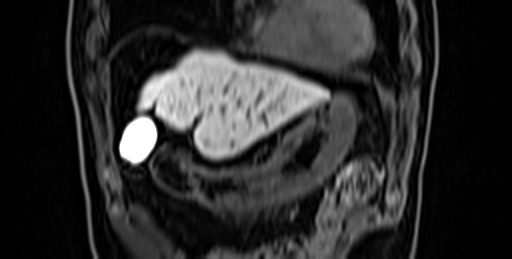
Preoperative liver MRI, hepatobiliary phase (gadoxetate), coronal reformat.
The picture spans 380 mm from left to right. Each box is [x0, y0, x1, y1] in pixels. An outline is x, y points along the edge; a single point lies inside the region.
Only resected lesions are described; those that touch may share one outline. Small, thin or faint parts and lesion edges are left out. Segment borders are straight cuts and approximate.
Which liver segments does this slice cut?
Segments 2, 3 and 4.
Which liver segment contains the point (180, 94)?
Segment 4.